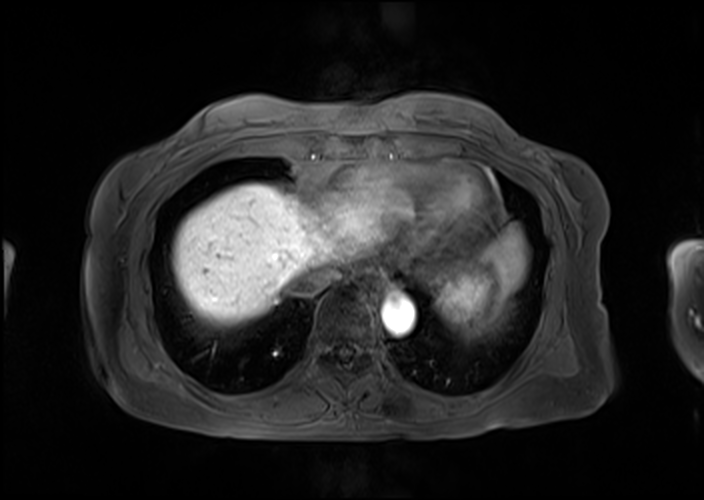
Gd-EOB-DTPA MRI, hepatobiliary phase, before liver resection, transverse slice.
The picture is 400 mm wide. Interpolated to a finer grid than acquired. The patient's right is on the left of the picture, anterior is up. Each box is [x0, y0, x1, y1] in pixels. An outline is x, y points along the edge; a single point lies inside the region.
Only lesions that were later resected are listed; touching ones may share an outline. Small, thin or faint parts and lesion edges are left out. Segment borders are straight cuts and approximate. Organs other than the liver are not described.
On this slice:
- Segment 2: outline 312,220 313,223 325,234 327,243 329,244 329,253 327,254 327,257 323,261 320,261 317,265 314,265 314,230 312,229 and outline 460,276 481,276 485,278 489,293 487,294 487,301 473,317 463,321 452,321 444,317 436,309 436,300 440,297 442,290
- Segment 4: outline 248,184 269,186 309,212 313,230 311,267 296,267 190,217 224,192
- Segment 7: outline 268,294 275,294 275,299 269,307 239,321 210,319 201,311 198,311 194,305 200,302 239,300 240,298 267,296
- Segment 8: outline 188,218 297,269 275,293 192,303 182,291 174,269 176,238
This slice passes through no resected lesion.